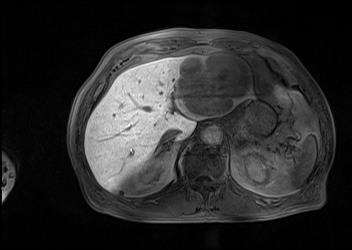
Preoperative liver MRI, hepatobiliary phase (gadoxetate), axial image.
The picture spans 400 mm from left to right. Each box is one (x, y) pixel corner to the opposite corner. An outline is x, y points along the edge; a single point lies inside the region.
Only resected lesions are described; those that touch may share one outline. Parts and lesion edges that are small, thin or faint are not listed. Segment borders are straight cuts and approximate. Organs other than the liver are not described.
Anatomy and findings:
- Couinaud segment I: (177, 121)
- Couinaud segment II: (211, 86)
- Couinaud segment IV: (151, 83)
- Couinaud segment VII: (111, 156)
- Couinaud segment VIII: (120, 111)
- Liver lesion: (175, 54) to (251, 117); located in Couinaud segment II; measuring 91 mm on this slice; hypointense to the surrounding liver